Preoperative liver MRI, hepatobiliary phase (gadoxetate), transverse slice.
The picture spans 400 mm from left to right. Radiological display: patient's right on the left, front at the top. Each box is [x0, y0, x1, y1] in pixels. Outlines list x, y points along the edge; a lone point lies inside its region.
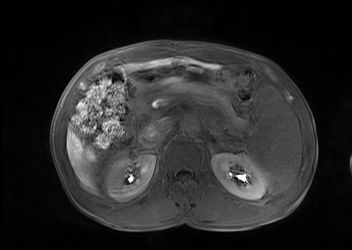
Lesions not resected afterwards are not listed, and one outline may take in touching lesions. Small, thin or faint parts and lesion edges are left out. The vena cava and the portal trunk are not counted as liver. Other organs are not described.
Liver: outline 68,126 76,135 78,145 85,159 88,171 95,181 95,186 93,188 91,188 85,184 74,170 72,165 73,162 71,161 67,151 and outline 170,56 188,57 205,63 218,64 221,66 221,67 218,69 210,69 192,63 179,63 178,64 164,64 160,66 152,67 148,69 143,69 138,71 128,71 123,66 125,64 127,64 129,62 154,60 155,59 164,58. The spleen occupies [249, 87, 300, 192]. The right back muscle group (paraspinal) is seen at (157, 208). The left back muscle group (paraspinal) occupies [186, 185, 260, 223].
This slice passes through no resected lesion.